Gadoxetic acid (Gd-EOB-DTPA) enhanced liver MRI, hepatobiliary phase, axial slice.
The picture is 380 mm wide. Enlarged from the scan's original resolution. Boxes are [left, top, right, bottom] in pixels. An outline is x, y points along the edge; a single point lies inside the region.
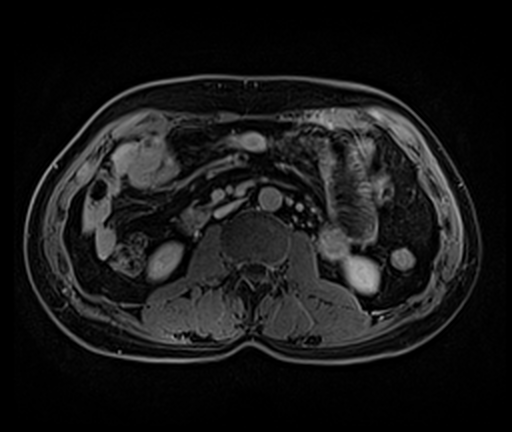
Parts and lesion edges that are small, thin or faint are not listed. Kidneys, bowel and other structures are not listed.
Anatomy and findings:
- Right back muscle group (paraspinal): [144, 288, 241, 339]
- Left back muscle group (paraspinal): [258, 296, 367, 343]